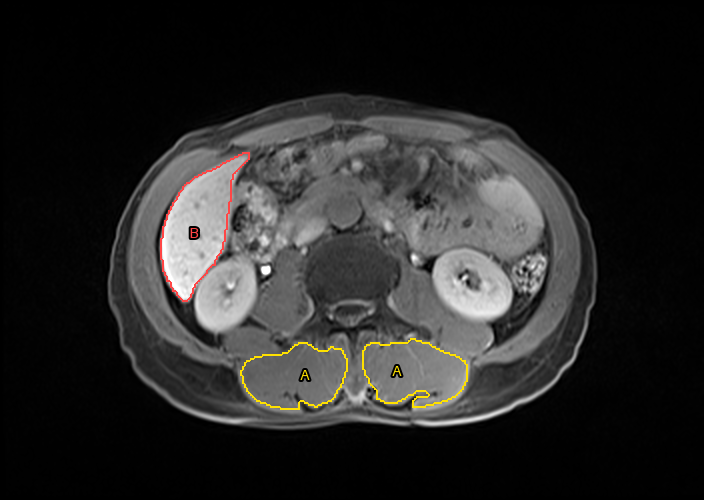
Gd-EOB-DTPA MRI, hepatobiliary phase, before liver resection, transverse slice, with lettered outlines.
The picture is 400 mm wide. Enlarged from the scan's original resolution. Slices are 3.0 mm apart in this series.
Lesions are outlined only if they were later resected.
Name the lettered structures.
A: paraspinal muscle group
B: liver